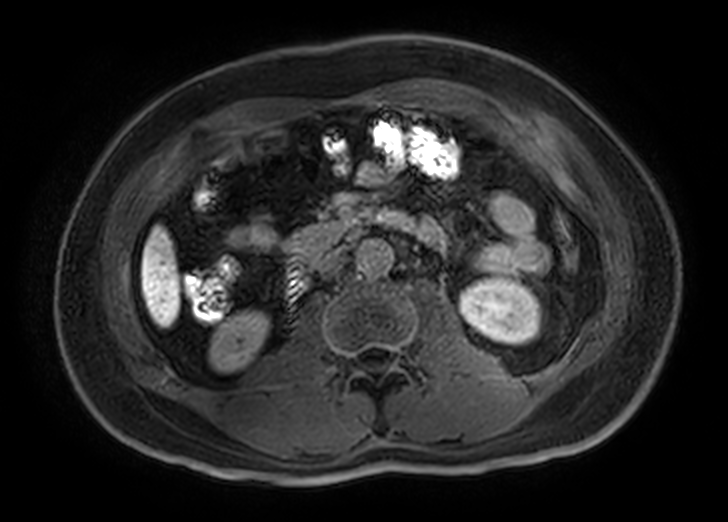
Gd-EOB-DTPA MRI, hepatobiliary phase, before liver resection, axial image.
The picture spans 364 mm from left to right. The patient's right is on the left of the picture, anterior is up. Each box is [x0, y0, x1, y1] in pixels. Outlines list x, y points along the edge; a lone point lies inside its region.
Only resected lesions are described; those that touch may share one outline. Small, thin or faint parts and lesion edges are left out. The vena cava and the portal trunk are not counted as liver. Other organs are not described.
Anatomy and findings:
- Liver: [142, 228, 177, 325]
- Right paraspinal musculature: [222, 386, 373, 455]
- Left paraspinal musculature: [384, 376, 529, 441]
No resected lesion lies on this slice.